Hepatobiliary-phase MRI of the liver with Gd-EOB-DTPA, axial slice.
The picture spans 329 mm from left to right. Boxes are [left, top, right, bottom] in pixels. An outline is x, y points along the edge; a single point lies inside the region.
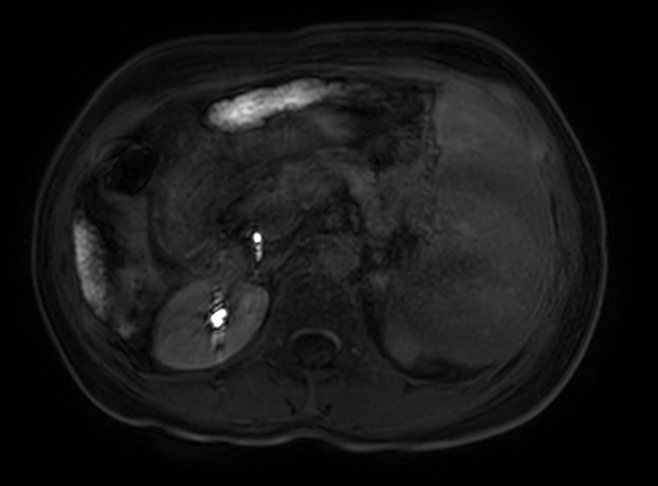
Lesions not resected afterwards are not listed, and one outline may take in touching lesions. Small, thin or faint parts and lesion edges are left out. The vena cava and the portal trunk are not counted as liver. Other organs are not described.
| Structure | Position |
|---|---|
| liver | box [74, 220, 99, 313] and outline 300,80 319,82 333,93 315,105 266,115 261,123 252,123 247,127 214,131 204,121 204,116 218,102 229,102 254,90 277,88 |
| spleen | [398, 82, 553, 365] |
No lesion that was later resected is cut by this slice.